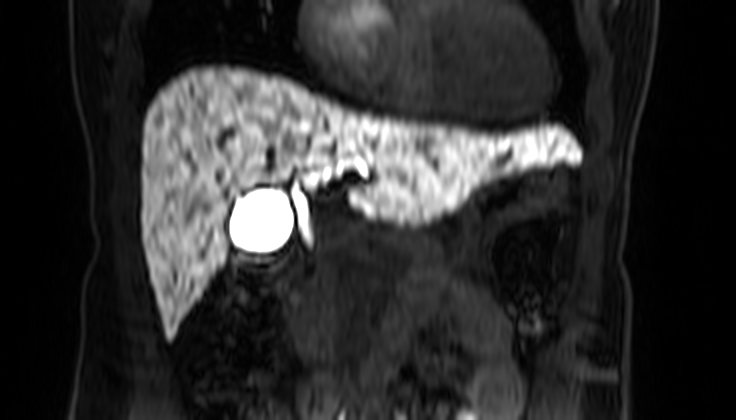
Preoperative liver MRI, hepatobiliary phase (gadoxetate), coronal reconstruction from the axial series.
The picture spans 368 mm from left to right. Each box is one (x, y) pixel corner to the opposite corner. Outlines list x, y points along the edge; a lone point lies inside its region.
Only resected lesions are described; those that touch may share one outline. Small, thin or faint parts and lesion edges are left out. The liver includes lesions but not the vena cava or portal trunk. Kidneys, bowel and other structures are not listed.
{"liver": "outline 197,64 272,72 387,120 477,132 560,124 573,129 567,134 579,141 581,158 574,167 521,167 487,179 448,219 414,227 383,223 348,198 368,186 364,163 255,187 229,205 223,266 173,343 154,302 142,238 142,125 160,89"}
No lesion that was later resected is cut by this slice.